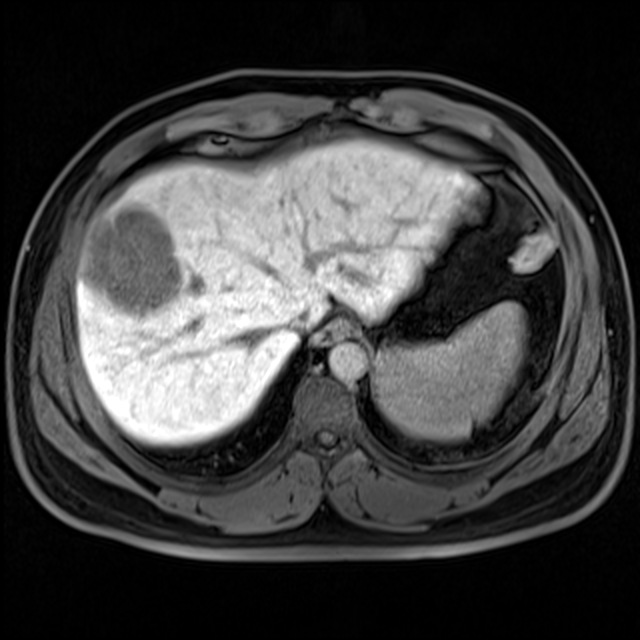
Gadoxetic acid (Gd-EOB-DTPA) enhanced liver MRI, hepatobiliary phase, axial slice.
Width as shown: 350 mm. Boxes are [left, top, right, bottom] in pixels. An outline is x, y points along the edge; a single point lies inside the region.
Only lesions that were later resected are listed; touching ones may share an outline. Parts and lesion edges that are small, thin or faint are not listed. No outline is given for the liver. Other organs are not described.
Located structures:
- Spleen: outline 502,304 513,304 521,312 523,351 517,377 503,392 499,405 473,429 459,435 418,435 394,423 376,395 378,358 388,348 437,350
- Hepatic lesion: outline 128,200 143,200 167,220 175,236 173,255 181,262 183,270 179,297 157,317 150,317 143,323 127,315 110,313 80,281 80,254 90,226 100,216 113,220 116,210; measuring 68 mm on this slice